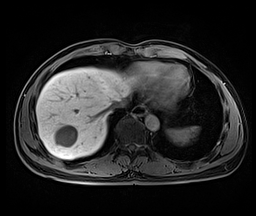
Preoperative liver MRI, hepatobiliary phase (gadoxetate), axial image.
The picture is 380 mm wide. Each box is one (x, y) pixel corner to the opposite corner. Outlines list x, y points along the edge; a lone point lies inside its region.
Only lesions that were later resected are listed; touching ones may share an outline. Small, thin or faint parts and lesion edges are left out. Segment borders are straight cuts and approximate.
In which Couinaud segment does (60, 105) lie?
Segment VIII.
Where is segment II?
Outline 101,69 112,71 124,77 133,78 135,81 132,85 130,91 118,100 109,101.
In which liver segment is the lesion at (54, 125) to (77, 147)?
Segment VII.
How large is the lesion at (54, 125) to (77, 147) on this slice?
About 38 mm.
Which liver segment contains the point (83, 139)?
Segment VII.
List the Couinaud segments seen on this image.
Segments II, IV, VII and VIII.
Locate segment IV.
Outline 88,67 100,69 108,100 101,98 54,76 64,71.